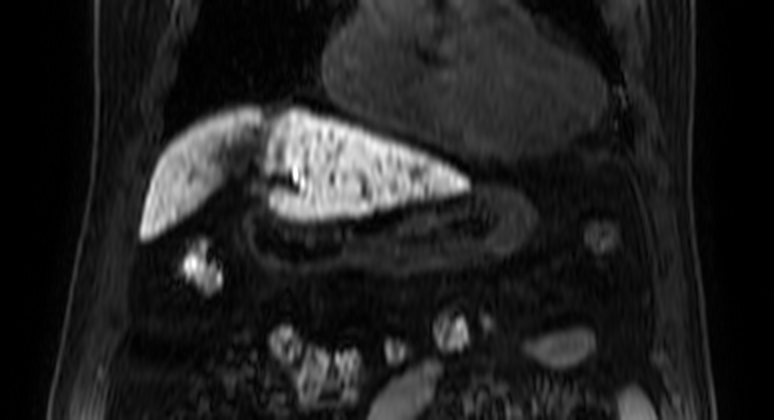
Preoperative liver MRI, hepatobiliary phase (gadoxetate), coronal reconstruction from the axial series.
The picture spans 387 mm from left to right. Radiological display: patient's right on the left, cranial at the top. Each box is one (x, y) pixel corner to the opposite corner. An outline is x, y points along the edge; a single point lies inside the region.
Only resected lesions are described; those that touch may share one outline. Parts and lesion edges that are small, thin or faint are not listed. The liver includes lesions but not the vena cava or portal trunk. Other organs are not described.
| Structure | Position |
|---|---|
| liver | outline 227,104 318,108 351,124 368,124 373,132 390,132 454,168 465,181 463,190 381,203 344,219 287,219 269,211 266,201 273,184 296,188 294,177 304,171 227,171 225,186 206,203 171,223 174,231 146,242 148,205 170,145 195,120 |
| lesion | (376, 160) to (435, 191); measuring 31 mm on this slice |